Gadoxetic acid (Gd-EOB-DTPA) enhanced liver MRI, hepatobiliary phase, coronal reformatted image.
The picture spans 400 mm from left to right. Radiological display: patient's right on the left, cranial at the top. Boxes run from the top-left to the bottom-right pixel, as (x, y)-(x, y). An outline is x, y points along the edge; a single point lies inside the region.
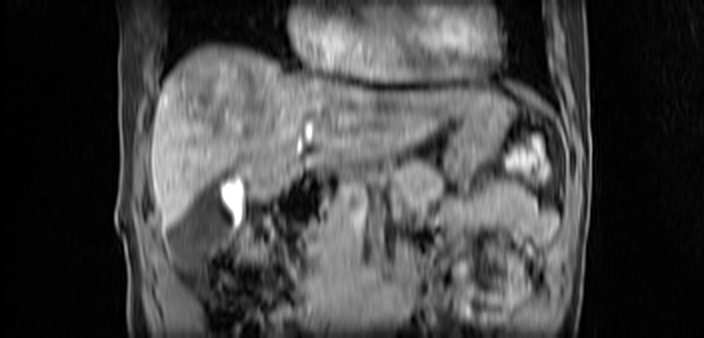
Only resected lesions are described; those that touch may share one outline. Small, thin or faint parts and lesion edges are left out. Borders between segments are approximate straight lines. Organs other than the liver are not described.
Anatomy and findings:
- Segment II: outline (328, 85) (343, 85) (345, 90) (370, 90) (373, 95) (462, 90) (469, 98) (451, 105) (439, 125) (424, 136) (320, 136) (330, 114)
- Segment III: outline (320, 137) (416, 137) (417, 141) (408, 142) (406, 147) (393, 147) (390, 152) (377, 152) (375, 157) (339, 157) (336, 163) (321, 163) (318, 157) (322, 146)
- Segment IV: outline (252, 48) (274, 63) (283, 79) (327, 85) (329, 114) (319, 136) (297, 149) (303, 172) (292, 184) (283, 184) (281, 194) (248, 204) (250, 186) (236, 178) (242, 167) (236, 143) (246, 135) (244, 54)
- Segment V: outline (152, 153) (238, 153) (241, 167) (221, 168) (210, 179) (204, 179) (177, 220) (169, 221) (165, 226) (152, 178)
- Segment VIII: outline (211, 42) (236, 42) (239, 48) (251, 48) (243, 54) (243, 109) (247, 112) (247, 120) (245, 135) (235, 143) (237, 152) (152, 152) (156, 112) (168, 75) (196, 48) (208, 48)
- Focal liver lesion: outline (211, 42) (236, 42) (265, 59) (265, 104) (272, 110) (258, 115) (227, 110) (220, 131) (213, 131) (208, 120) (190, 120) (188, 101) (180, 93) (180, 70) (188, 67) (186, 59) (196, 48); lying in segment VIII with extension into segment IV; longest diameter 57 mm here